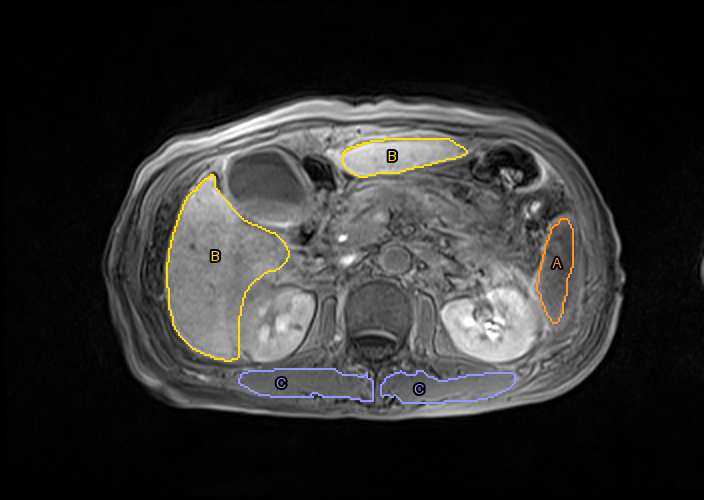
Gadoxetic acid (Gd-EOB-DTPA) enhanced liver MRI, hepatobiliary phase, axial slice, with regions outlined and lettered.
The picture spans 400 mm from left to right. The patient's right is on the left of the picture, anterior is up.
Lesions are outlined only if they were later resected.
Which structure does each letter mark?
A: spleen
B: liver
C: paraspinal musculature